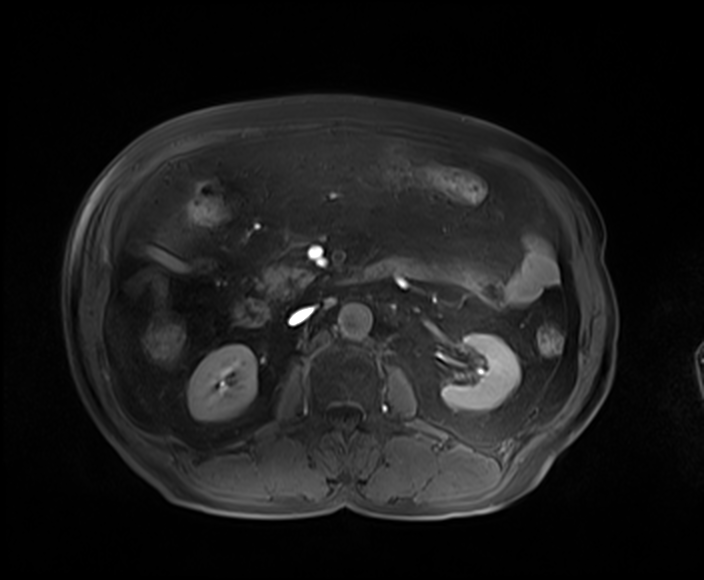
Preoperative liver MRI, hepatobiliary phase (gadoxetate), axial slice.
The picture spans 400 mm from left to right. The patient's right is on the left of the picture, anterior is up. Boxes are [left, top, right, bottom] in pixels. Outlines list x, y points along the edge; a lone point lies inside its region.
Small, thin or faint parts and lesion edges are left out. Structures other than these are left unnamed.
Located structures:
- Right back muscle group (paraspinal): [198, 442, 339, 501]
- Left back muscle group (paraspinal): [356, 438, 501, 503]